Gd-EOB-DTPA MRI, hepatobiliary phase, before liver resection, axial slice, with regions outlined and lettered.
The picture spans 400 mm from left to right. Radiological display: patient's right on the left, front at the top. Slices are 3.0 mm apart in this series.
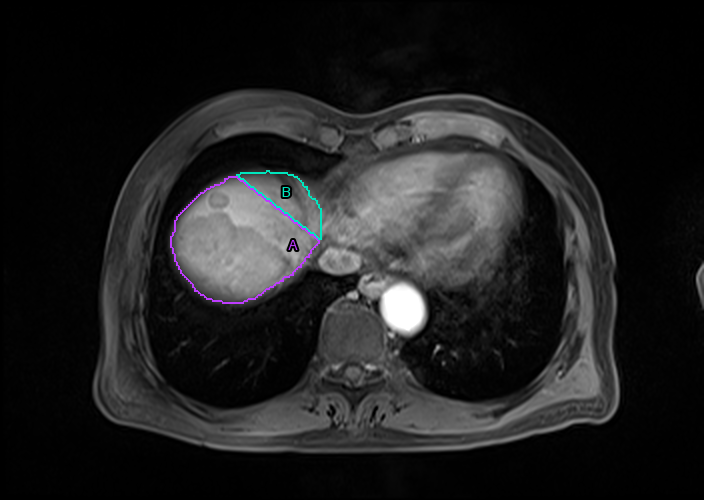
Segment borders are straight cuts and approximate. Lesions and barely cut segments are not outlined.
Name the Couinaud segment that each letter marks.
A: segment VIII
B: segment IV